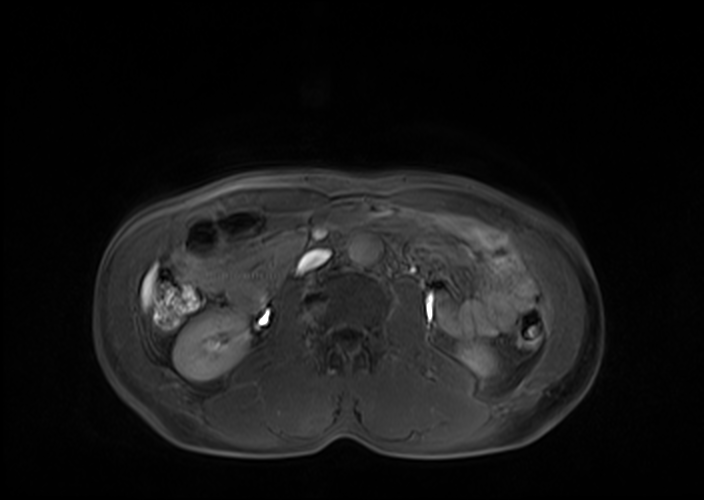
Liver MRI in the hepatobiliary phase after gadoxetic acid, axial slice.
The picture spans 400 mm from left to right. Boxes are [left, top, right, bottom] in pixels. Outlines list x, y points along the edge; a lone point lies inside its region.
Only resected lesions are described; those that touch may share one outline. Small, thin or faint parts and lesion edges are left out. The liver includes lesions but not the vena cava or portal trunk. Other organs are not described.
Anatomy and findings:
- Liver: [142, 266, 157, 307]
- Right paraspinal muscle group: (299, 400)
- Left paraspinal muscle group: (392, 401)
No resected lesion lies on this slice.